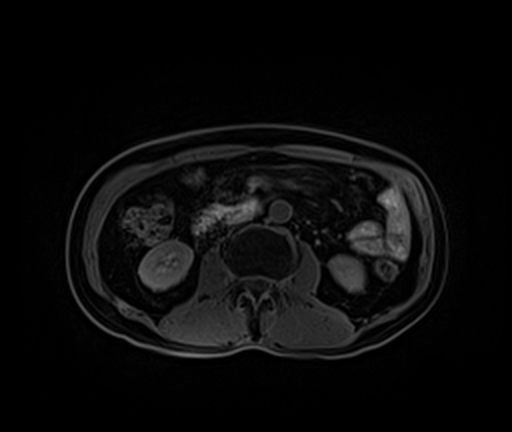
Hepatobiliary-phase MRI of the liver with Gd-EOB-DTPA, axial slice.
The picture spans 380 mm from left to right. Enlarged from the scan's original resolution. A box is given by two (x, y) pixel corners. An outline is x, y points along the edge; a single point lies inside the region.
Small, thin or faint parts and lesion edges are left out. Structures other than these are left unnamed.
Anatomy and findings:
- Right paraspinal muscle group: outline (210, 298) (227, 300) (227, 309) (230, 312) (238, 306) (247, 312) (245, 339) (224, 341) (221, 345) (196, 345) (170, 337) (158, 329) (166, 318) (171, 318) (176, 312)
- Left paraspinal muscle group: outline (274, 304) (305, 304) (317, 308) (351, 324) (351, 333) (339, 345) (282, 345) (272, 341) (267, 333) (260, 331) (260, 312) (269, 310)